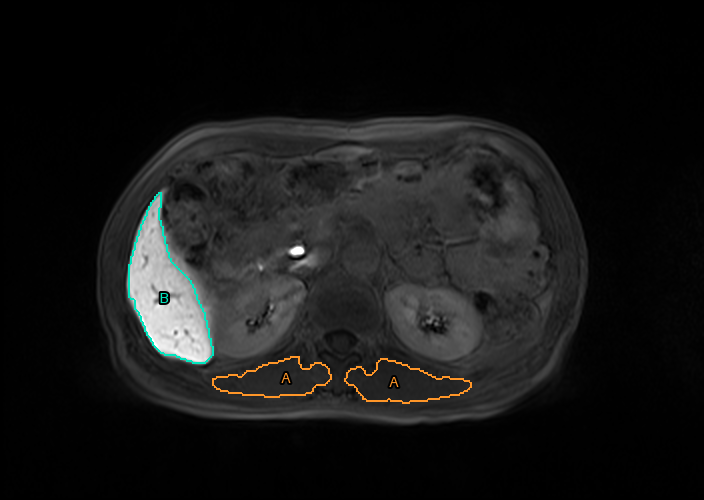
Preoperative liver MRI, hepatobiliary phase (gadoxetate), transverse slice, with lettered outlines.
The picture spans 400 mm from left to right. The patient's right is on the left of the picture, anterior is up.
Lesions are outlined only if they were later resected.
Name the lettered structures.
A: paraspinal muscle group (erector spinae)
B: liver